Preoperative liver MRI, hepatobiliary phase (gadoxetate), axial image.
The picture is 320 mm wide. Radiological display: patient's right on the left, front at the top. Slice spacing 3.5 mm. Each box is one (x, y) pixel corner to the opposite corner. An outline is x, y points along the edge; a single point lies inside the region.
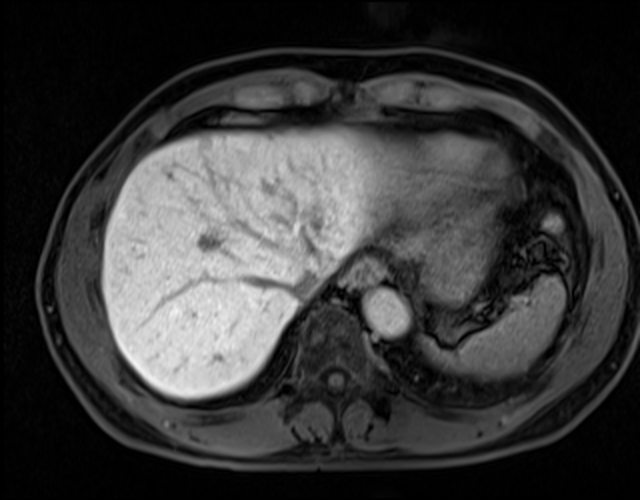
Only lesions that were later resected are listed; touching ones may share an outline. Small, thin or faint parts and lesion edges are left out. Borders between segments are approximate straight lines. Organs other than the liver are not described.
{"segment I (caudate lobe)": "(325, 263)", "segment II (left lateral section, superior)": "(349, 179)", "segment IV (left medial section)": "(256, 176)", "segment VII (right posterior section, superior)": "(187, 340)", "segment VIII (right anterior section, superior)": "(156, 229)"}
This slice passes through no resected lesion.